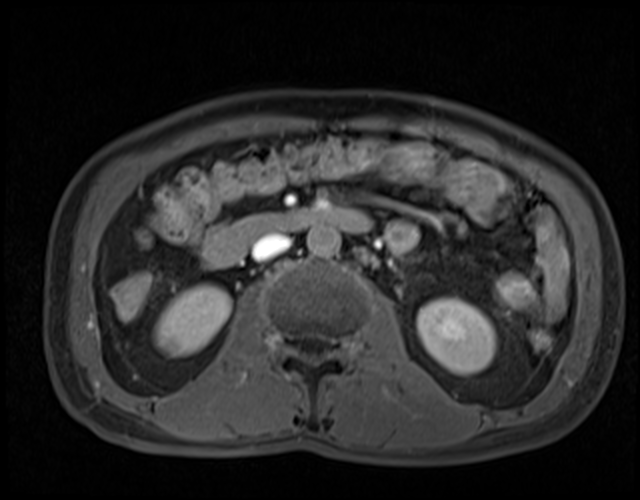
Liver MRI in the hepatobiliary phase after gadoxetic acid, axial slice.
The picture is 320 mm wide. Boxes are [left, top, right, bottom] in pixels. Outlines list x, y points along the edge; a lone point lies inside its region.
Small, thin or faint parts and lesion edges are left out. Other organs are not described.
{"right back muscle group (paraspinal)": "[158, 370, 305, 439]", "left back muscle group (paraspinal)": "[322, 374, 477, 445]"}